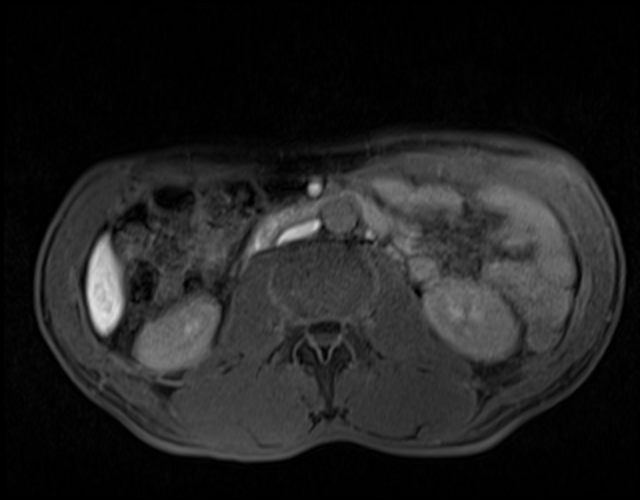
Gd-EOB-DTPA MRI, hepatobiliary phase, before liver resection, transverse slice.
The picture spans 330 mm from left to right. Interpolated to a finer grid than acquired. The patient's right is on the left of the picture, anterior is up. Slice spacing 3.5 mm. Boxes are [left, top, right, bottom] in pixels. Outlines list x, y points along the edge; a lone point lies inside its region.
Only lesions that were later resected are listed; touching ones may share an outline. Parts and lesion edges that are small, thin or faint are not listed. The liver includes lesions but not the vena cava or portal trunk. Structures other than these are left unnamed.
Liver: outline 104,232 111,236 117,277 125,298 123,317 109,337 96,331 86,301 88,262. The right paraspinal muscle group (erector spinae) lies at (248, 405). Left paraspinal muscle group (erector spinae): outline 380,360 457,380 477,396 477,415 457,431 425,437 418,435 419,427 407,435 388,435 352,423 336,401 338,378 350,366 371,368.